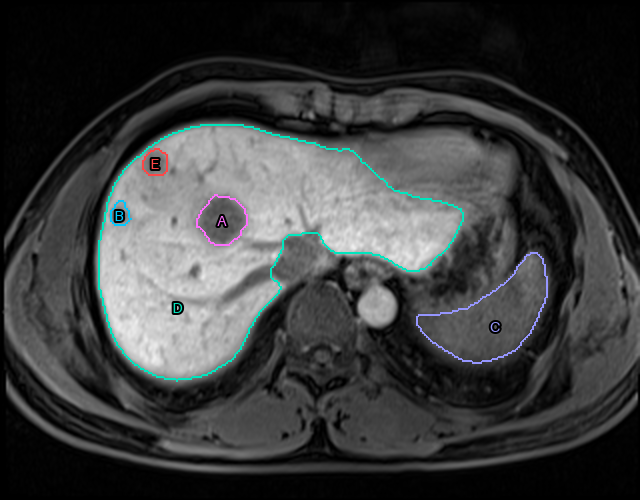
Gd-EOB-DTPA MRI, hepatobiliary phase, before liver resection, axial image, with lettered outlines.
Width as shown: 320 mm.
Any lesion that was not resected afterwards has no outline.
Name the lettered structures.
A: focal liver lesion (later resected)
B: focal liver lesion (later resected)
C: spleen
D: liver
E: focal liver lesion (later resected)